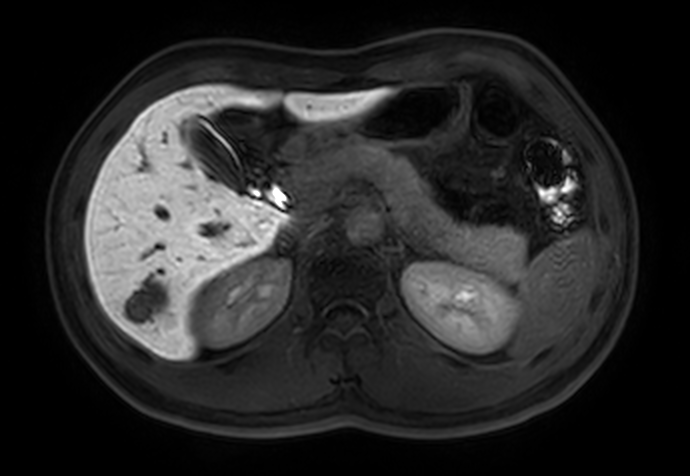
Gd-EOB-DTPA MRI, hepatobiliary phase, before liver resection, axial image.
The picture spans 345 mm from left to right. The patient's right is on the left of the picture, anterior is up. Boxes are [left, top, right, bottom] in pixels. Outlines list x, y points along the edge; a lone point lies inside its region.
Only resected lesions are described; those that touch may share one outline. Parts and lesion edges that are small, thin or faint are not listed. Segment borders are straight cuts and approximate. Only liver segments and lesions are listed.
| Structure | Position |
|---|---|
| segment III | outline 378,88 387,90 387,93 373,105 359,113 335,119 302,119 290,111 282,99 292,92 345,94 |
| segment IV | outline 198,86 231,86 246,92 269,92 275,94 277,99 269,105 232,103 207,113 184,115 168,96 |
| segment V | outline 164,98 169,98 183,114 179,135 203,175 242,198 269,206 277,216 273,235 86,229 88,202 106,158 134,120 |
| segment VI | outline 86,230 271,236 271,241 265,249 220,269 195,288 187,312 193,351 189,357 170,359 122,329 100,303 88,269 |
| liver lesion | outline 152,282 161,282 167,288 169,301 143,323 134,323 124,315 126,300 142,284; located in segment VI; longest diameter 25 mm here; hypointense to the surrounding liver |